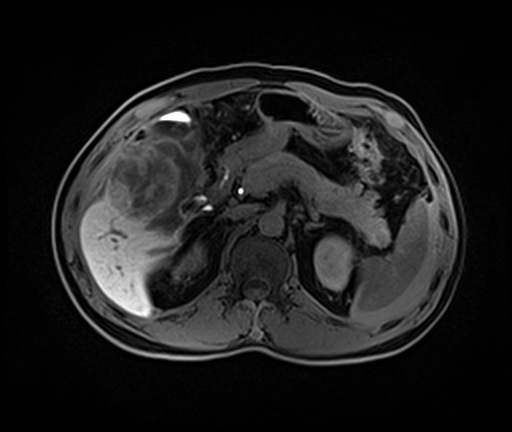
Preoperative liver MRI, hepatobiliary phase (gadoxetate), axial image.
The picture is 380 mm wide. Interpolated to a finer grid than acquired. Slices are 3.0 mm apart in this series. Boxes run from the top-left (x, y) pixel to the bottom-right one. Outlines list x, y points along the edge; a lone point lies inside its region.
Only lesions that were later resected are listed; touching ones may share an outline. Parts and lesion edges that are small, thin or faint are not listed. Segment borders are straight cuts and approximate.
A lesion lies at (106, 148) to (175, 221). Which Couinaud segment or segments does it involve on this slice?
Segment V.
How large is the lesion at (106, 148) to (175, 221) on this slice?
About 58 mm.
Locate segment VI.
Outline 150,232 177,232 179,247 169,259 164,259 145,274 143,291 153,311 150,311 149,315 136,315 106,297 102,288 94,281 78,234.
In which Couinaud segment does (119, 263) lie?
Segment VI.
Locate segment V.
Outline 146,138 175,140 189,160 191,187 181,204 181,227 177,231 149,233 78,233 84,210 102,197 104,178 120,150 131,148 136,142.
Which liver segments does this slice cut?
Segments V and VI.
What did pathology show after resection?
Hepatocellular carcinoma.